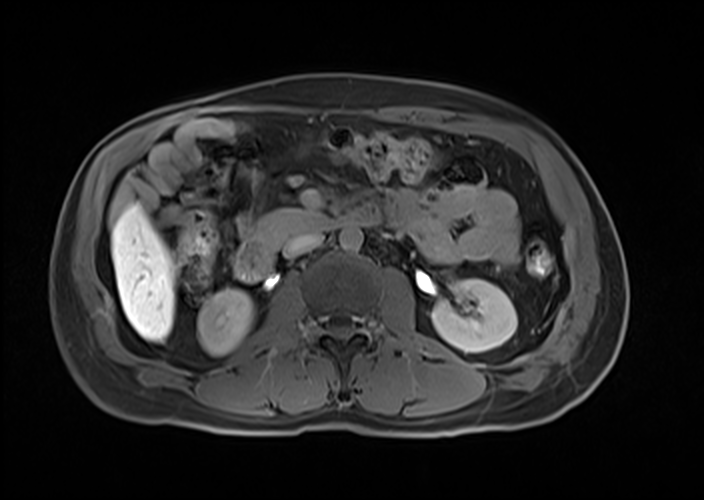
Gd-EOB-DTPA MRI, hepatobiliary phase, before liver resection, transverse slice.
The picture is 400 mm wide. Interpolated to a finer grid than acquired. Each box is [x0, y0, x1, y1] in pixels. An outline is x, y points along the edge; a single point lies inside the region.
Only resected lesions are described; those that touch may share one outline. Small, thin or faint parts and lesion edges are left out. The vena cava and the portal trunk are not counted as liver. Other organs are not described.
On this slice:
- Liver: outline 136,202 153,224 167,255 173,258 173,325 163,341 146,339 136,331 124,313 116,287 112,226 114,220
- Right paraspinal muscle group: outline 278,356 299,356 302,362 323,360 333,366 333,391 321,407 301,413 286,413 279,407 268,407 259,413 236,413 216,407 200,395 202,382 220,374 233,374 258,360
- Left paraspinal muscle group: outline 382,346 402,360 413,352 424,364 475,368 485,387 471,403 447,413 412,415 417,399 404,403 397,415 372,413 358,401 352,366 358,358 377,362